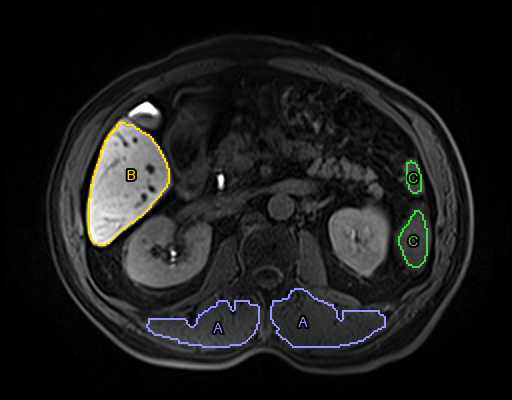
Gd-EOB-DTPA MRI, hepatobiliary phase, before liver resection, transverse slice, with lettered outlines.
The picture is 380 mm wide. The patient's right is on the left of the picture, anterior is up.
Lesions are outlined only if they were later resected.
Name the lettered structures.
A: paraspinal muscle group
B: liver
C: spleen